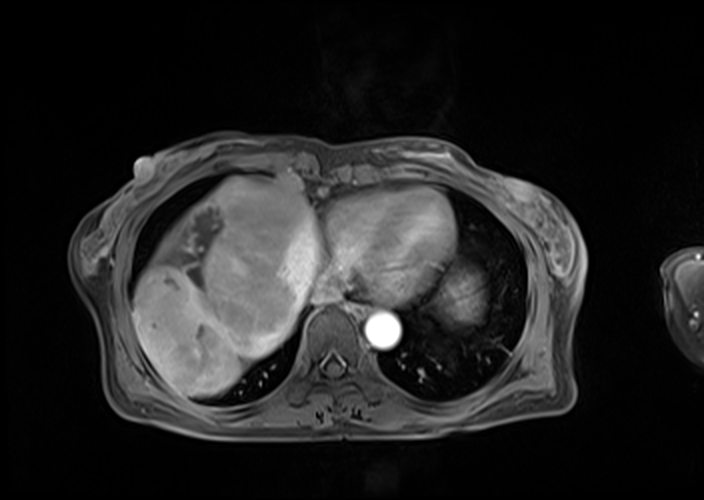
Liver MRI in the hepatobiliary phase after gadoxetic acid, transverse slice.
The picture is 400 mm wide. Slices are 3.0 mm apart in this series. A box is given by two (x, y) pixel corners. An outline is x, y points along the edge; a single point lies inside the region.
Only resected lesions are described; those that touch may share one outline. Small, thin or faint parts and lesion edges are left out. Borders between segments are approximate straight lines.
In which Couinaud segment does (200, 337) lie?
Segment VII (right posterior section, superior).
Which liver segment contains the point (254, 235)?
Segment VIII (right anterior section, superior).
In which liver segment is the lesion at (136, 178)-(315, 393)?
Segments VII and VIII.
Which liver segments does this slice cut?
Segments VII and VIII.